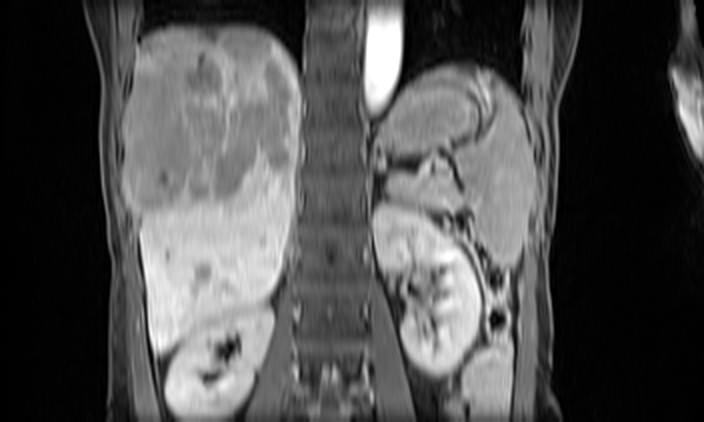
Gadoxetic acid (Gd-EOB-DTPA) enhanced liver MRI, hepatobiliary phase, coronal reconstruction from the axial series.
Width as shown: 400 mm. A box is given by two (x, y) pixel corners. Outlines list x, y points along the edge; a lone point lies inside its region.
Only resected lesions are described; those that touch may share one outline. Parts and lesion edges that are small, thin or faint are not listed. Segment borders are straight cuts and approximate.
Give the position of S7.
(122, 26)-(301, 231).
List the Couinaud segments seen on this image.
S6 and S7.
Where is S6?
(140, 232)-(287, 352).
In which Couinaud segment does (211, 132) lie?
S7.
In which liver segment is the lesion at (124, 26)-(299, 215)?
S7.
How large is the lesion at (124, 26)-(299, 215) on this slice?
About 128 mm.
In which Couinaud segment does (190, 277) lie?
S6.
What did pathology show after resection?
Hepatocellular carcinoma.